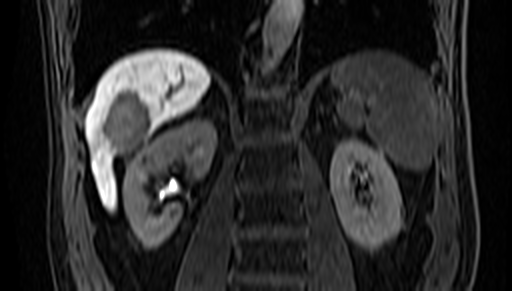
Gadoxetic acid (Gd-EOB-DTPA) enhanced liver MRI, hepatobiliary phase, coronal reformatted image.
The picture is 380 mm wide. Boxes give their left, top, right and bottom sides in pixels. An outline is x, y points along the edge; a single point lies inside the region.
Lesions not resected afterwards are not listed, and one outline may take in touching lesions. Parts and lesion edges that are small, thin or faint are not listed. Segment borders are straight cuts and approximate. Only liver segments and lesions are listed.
Segment VI occupies outline (91, 105) (193, 105) (188, 112) (155, 128) (151, 140) (143, 140) (132, 153) (113, 154) (111, 172) (115, 204) (112, 209) (100, 196) (92, 168) (92, 150) (86, 136) (86, 118). Segment VII lies at outline (146, 49) (171, 49) (173, 53) (183, 53) (185, 57) (193, 57) (195, 61) (199, 61) (209, 77) (209, 83) (199, 99) (194, 104) (94, 104) (98, 82) (104, 73) (122, 57) (132, 57) (134, 53) (144, 53). The liver lesion is seen at outline (123, 89) (139, 90) (151, 122) (149, 140) (141, 140) (139, 144) (135, 144) (130, 153) (117, 153) (116, 146) (104, 140) (106, 114) (114, 103) (112, 98), located in segment VI with extension into segment VII, measuring 50 mm on this slice, darker than the surrounding parenchyma.